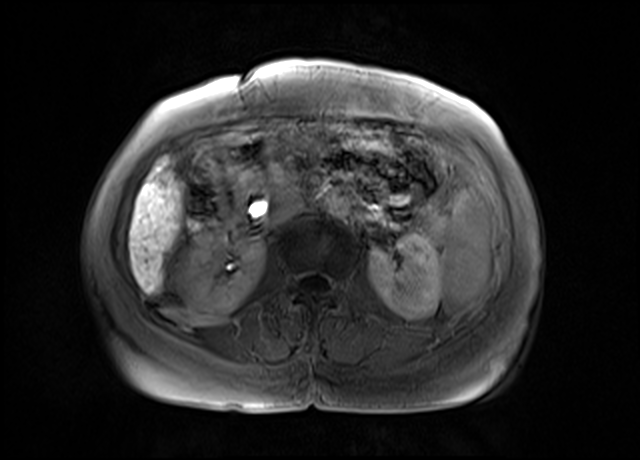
Gd-EOB-DTPA MRI, hepatobiliary phase, before liver resection, transverse slice.
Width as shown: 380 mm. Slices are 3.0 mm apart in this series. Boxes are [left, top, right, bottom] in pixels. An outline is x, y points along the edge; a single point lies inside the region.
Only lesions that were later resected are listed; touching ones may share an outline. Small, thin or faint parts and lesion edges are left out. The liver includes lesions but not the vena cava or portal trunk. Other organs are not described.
{"liver": "[130, 178, 177, 291]", "spleen": "[442, 190, 489, 313]", "right paraspinal musculature": "[196, 310, 299, 361]", "left paraspinal musculature": "(367, 339)"}